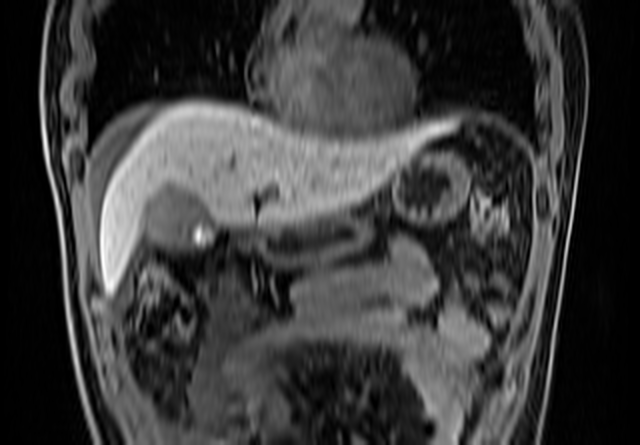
Gd-EOB-DTPA MRI, hepatobiliary phase, before liver resection, coronal reconstruction from the axial series.
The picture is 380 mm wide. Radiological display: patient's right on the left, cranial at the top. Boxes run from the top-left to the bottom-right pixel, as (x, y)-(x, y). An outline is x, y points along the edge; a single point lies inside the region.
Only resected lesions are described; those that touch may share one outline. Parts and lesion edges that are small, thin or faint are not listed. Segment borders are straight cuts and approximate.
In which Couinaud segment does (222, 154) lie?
Segment 4.
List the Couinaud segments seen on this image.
Segments 2, 3, 4, 5 and 8.
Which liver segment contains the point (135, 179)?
Segment 8.